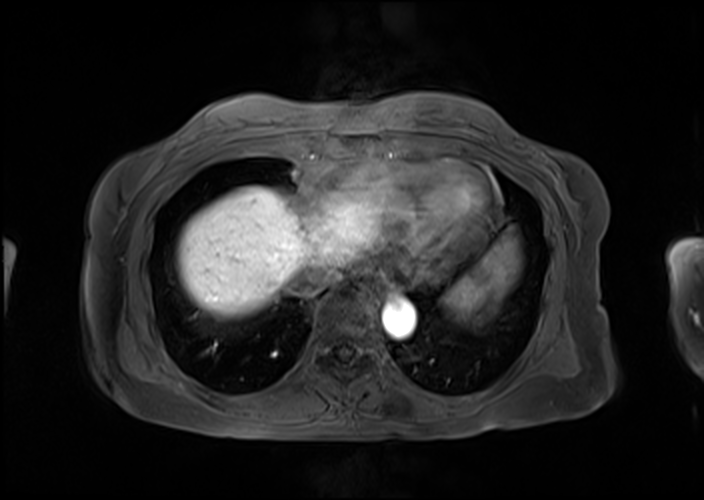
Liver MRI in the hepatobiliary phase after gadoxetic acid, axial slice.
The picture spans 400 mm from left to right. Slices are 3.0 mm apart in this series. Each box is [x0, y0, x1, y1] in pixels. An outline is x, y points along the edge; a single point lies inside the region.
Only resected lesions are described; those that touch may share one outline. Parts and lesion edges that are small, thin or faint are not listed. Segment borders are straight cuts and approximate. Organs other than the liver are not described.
Segment IV lies at outline 246,188 269,190 291,212 307,244 307,255 299,265 290,265 196,221 216,202. Segment VII is seen at outline 254,296 267,297 259,305 256,305 247,311 240,311 239,313 222,313 221,311 216,311 215,309 208,307 204,303 217,302 218,300 253,298. Segment VIII: outline 192,220 273,256 293,269 269,295 200,301 188,289 180,269 180,244.
No resected lesion lies on this slice.